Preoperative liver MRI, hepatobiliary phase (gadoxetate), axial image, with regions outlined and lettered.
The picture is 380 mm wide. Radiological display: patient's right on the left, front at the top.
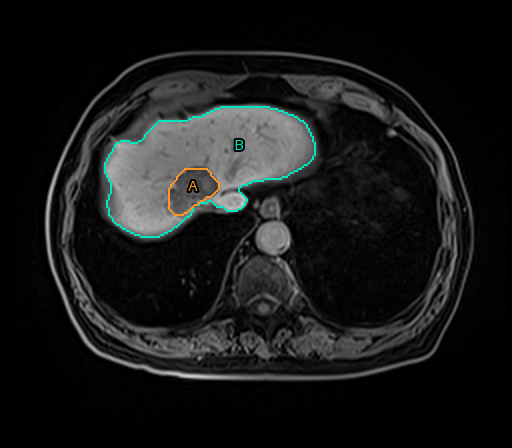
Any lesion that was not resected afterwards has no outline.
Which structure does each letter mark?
A: lesion (later resected)
B: liver